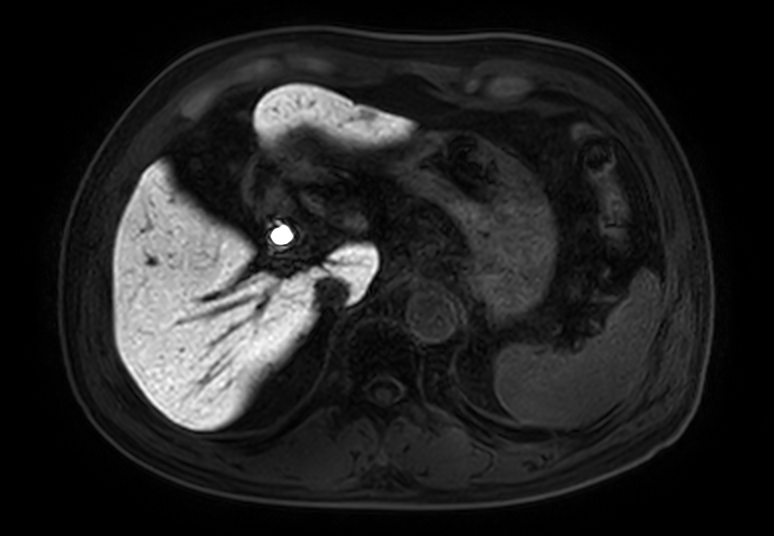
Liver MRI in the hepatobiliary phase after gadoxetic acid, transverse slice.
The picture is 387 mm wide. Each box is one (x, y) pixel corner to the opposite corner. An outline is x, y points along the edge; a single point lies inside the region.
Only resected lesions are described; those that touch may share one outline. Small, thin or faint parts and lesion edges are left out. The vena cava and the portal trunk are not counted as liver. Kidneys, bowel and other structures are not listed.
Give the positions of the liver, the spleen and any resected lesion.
Liver: outline 166,160 171,187 249,246 244,280 262,272 278,280 309,274 352,246 371,248 379,258 375,279 359,299 350,299 335,279 312,279 315,303 305,327 255,370 235,411 203,429 166,417 144,397 124,369 116,339 116,242 140,182 and outline 290,86 351,96 359,100 362,108 395,114 405,122 405,127 393,139 366,147 352,143 343,133 321,123 290,121 273,141 266,141 258,133 254,110 268,94. The spleen is seen at outline 644,268 659,280 659,307 645,351 617,399 593,417 569,425 524,423 506,411 494,389 496,358 506,348 577,352 602,333 614,306 630,293 630,282.
No resected lesion lies on this slice.